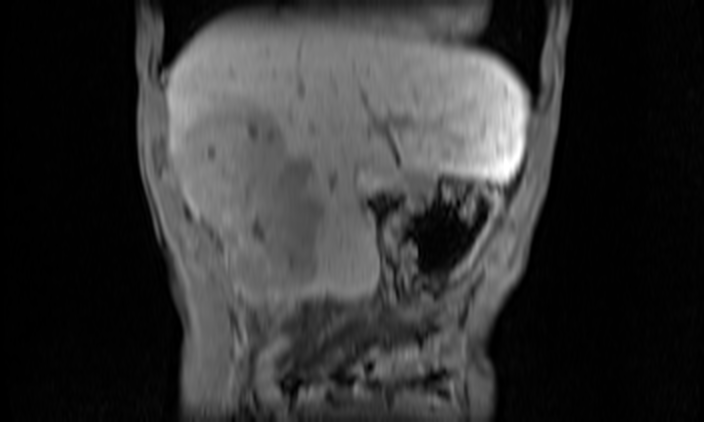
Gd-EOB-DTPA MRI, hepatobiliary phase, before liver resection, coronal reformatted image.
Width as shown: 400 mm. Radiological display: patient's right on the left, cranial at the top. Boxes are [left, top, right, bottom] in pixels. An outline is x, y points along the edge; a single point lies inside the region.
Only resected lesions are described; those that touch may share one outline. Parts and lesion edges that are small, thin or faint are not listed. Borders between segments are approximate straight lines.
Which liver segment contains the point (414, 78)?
Segment II.
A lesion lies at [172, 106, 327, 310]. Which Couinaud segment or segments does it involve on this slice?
Segment V, extending into segment IV.
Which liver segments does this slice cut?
Segments II, III, IV, V, VI and VIII.